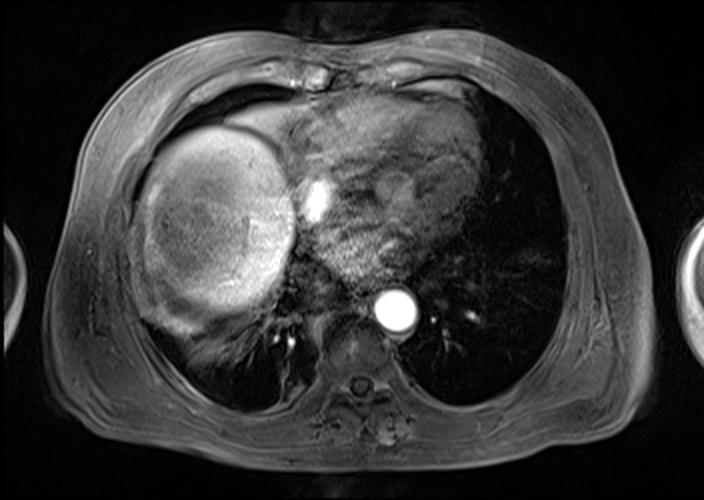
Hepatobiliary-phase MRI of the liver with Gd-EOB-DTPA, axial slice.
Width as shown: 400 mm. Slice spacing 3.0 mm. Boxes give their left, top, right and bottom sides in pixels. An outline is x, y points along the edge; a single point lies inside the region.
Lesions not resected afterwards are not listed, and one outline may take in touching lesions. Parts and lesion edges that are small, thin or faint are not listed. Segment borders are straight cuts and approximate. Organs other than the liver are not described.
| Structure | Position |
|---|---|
| segment 8 | outline (212, 126) (233, 126) (253, 132) (273, 148) (283, 170) (295, 216) (293, 243) (271, 291) (259, 303) (233, 311) (200, 309) (175, 289) (164, 285) (150, 271) (142, 241) (144, 186) (158, 154) (172, 140) (192, 130) |
| focal liver lesion | outline (194, 144) (207, 144) (229, 152) (247, 180) (251, 235) (241, 271) (225, 289) (198, 287) (179, 269) (177, 275) (172, 273) (150, 233) (150, 216) (158, 199) (160, 170) (170, 158) (177, 156) (179, 160) (188, 151) (188, 146); in segment 8; measuring 85 mm on this slice; hypointense relative to the liver |